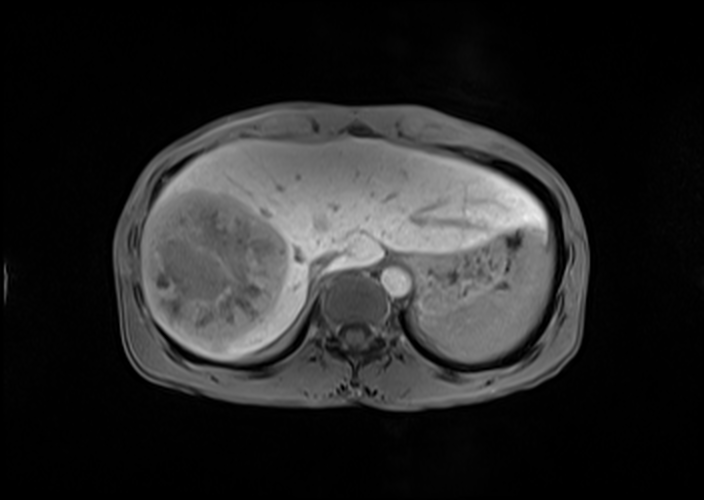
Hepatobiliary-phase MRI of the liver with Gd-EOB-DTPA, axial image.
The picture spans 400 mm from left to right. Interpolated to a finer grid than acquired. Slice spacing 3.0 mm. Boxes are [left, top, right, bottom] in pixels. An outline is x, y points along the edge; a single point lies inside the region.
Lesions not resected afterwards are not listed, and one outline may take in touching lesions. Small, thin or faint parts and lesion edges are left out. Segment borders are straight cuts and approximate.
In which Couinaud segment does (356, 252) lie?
Couinaud segment I.
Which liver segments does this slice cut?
Couinaud segments I, II, IV, VII and VIII.
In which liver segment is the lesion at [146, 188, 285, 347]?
Couinaud segment VII.